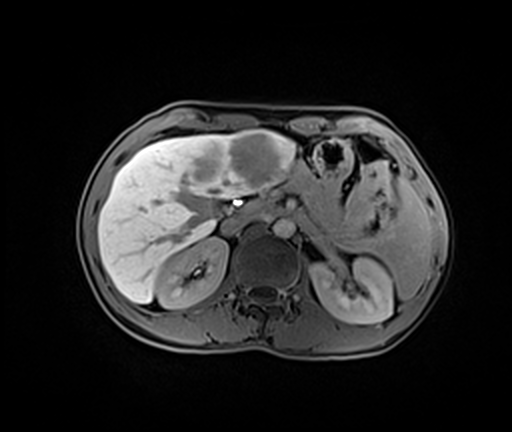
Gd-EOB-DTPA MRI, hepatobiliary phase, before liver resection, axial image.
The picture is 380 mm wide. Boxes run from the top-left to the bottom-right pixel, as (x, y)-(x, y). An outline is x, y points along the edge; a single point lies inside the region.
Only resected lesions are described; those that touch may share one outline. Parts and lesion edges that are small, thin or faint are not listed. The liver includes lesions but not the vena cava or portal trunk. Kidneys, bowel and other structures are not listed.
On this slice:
- Liver: outline (244, 132) (269, 132) (293, 144) (293, 157) (283, 177) (235, 197) (226, 197) (217, 189) (209, 195) (180, 189) (177, 201) (191, 215) (177, 239) (208, 220) (215, 225) (207, 235) (161, 262) (147, 303) (126, 297) (102, 261) (98, 239) (100, 214) (116, 174) (140, 150) (164, 140)
- Spleen: outline (398, 176) (403, 176) (421, 198) (431, 224) (431, 249) (425, 275) (421, 285) (409, 297) (404, 297) (398, 289) (396, 270) (392, 262) (376, 249) (394, 229) (402, 211) (396, 195)
- Right paraspinal muscle group (erector spinae): (154, 310)-(261, 343)
- Left paraspinal muscle group (erector spinae): (268, 314)-(377, 351)
- Hepatic lesion: (194, 132)-(279, 187); 66 mm across on this slice; hypointense relative to the liver